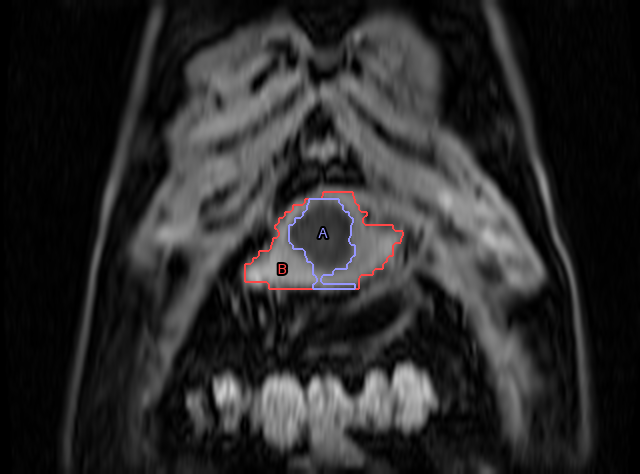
Gadoxetic acid (Gd-EOB-DTPA) enhanced liver MRI, hepatobiliary phase, coronal reconstruction from the axial series, with lettered outlines.
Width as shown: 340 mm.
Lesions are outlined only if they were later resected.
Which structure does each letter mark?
A: liver lesion (later resected)
B: liver